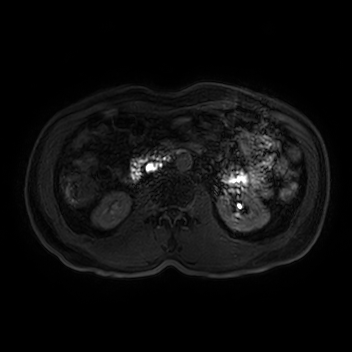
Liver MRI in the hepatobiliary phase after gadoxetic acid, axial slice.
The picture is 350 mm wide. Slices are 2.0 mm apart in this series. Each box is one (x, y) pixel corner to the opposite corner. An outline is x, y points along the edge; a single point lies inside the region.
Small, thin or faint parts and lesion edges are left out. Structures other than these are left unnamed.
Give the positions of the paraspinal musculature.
The right paraspinal musculature occupies (97, 224) to (170, 264). Left paraspinal musculature: (180, 224) to (254, 267).